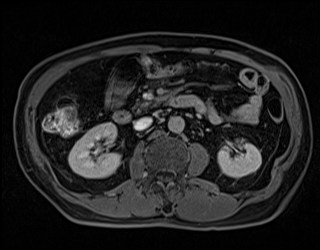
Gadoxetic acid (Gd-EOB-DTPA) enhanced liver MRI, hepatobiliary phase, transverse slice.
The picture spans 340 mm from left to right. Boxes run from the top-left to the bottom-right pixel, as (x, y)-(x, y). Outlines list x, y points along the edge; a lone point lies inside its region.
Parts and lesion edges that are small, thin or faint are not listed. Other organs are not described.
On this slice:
- Right back muscle group (paraspinal): (90, 188)-(163, 217)
- Left back muscle group (paraspinal): (170, 190)-(238, 219)